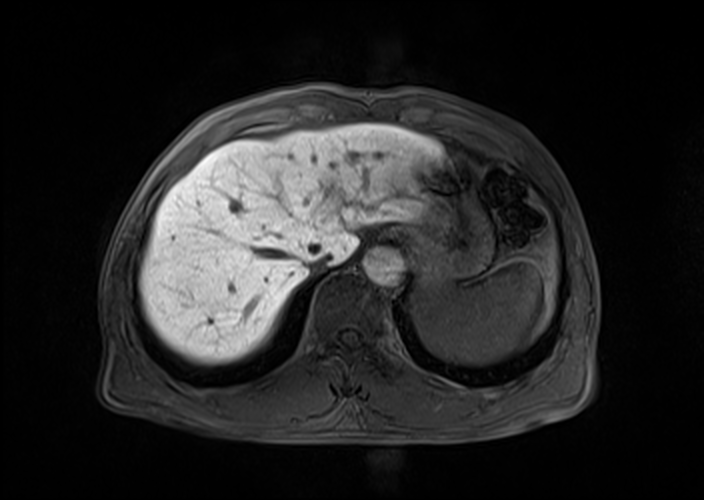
Gadoxetic acid (Gd-EOB-DTPA) enhanced liver MRI, hepatobiliary phase, axial image.
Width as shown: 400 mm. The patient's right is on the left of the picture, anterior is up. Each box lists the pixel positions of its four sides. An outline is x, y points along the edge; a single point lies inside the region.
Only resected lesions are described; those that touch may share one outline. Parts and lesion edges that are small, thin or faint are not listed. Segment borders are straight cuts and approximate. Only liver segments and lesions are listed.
Segment I is seen at (334, 239). Segment II: (378, 169). Segment IV lies at (293, 167). Segment VII: (214, 302). Segment VIII is seen at (219, 200).
No lesion that was later resected is cut by this slice.